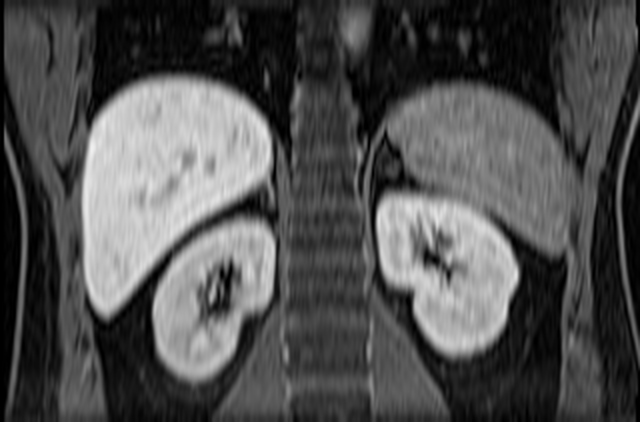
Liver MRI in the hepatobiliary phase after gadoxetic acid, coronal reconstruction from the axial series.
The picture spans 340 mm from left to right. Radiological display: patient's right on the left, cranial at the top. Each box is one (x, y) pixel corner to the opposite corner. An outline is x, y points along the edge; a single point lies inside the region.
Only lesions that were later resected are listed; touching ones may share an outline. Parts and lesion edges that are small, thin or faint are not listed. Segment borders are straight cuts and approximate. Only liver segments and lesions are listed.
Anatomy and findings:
- Segment VI (right posterior section, inferior): outline 84,191 240,191 241,196 233,197 230,203 221,203 208,217 189,223 175,242 169,243 155,258 119,308 103,315 100,309 94,308 84,268
- Segment VII (right posterior section, superior): outline 141,79 208,79 211,86 226,86 229,92 238,92 267,126 271,156 265,176 242,191 84,190 92,126 119,92 124,92 127,86 138,86